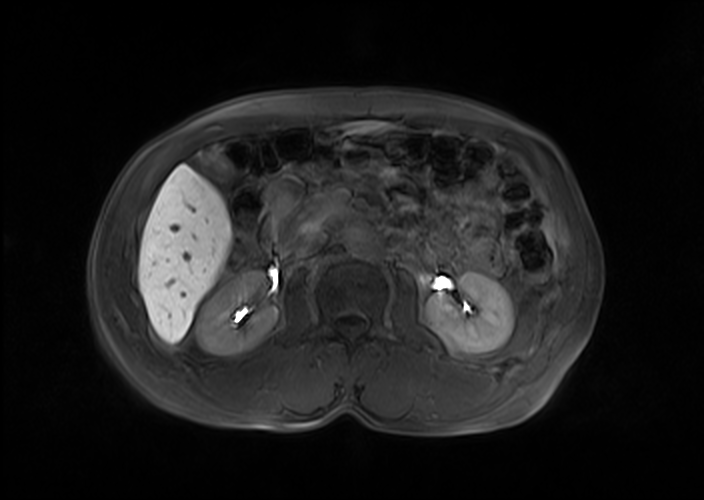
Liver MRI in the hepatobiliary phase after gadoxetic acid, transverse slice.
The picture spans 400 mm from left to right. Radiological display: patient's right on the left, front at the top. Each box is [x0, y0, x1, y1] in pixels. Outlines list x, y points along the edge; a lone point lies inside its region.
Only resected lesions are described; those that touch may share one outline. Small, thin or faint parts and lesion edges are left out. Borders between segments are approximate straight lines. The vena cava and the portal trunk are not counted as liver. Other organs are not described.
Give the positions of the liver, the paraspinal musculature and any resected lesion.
The liver is seen at outline 178,164 187,164 217,190 229,212 231,233 229,247 211,287 193,306 187,331 177,343 168,343 158,335 140,291 140,246 154,200. The right paraspinal musculature is seen at outline 284,348 341,352 341,375 329,388 327,397 311,409 236,409 210,397 202,383 204,372 212,366 253,360. The left paraspinal musculature occupies outline 366,350 419,354 477,370 489,376 493,391 485,403 463,413 416,417 406,411 399,417 386,417 362,403 360,386 350,373 354,356.
No lesion that was later resected is cut by this slice.